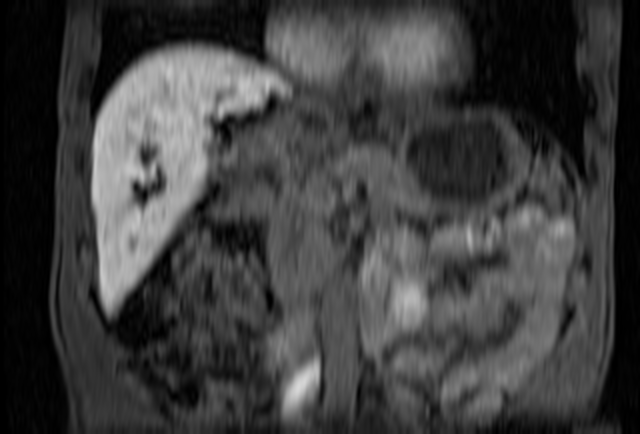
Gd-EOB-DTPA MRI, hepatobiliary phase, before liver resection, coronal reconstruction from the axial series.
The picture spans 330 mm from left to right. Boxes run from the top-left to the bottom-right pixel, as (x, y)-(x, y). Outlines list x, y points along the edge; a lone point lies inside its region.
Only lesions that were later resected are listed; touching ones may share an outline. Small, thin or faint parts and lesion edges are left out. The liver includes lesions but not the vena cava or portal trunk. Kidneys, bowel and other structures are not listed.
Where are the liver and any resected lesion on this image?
The liver is seen at outline (175, 41) (230, 47) (261, 68) (274, 68) (291, 93) (273, 94) (264, 107) (247, 107) (244, 114) (213, 116) (211, 133) (219, 140) (209, 150) (203, 177) (209, 188) (169, 232) (151, 276) (141, 279) (114, 318) (105, 318) (90, 195) (92, 130) (116, 76) (141, 54).
No lesion that was later resected is cut by this slice.